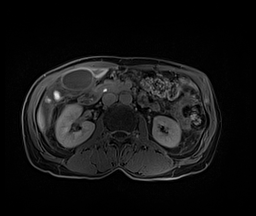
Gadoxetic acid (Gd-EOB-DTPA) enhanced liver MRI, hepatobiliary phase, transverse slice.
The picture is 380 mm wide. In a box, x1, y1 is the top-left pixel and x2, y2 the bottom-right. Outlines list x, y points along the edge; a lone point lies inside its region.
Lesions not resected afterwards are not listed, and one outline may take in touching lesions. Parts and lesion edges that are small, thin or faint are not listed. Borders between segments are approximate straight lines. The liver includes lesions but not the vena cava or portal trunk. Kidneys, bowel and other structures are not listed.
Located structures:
- Liver: (41, 123)
- Right paraspinal muscle group (erector spinae): outline 99,147 103,148 106,155 106,147 113,147 115,150 115,158 110,162 111,165 107,169 100,171 97,168 94,173 82,173 67,166 67,161 77,152 81,155 84,151 96,150
- Left paraspinal muscle group (erector spinae): outline 126,148 131,148 133,151 132,156 139,150 152,151 171,160 172,165 168,170 156,174 142,174 138,170 131,171 126,167 128,162 125,162 123,160 123,153